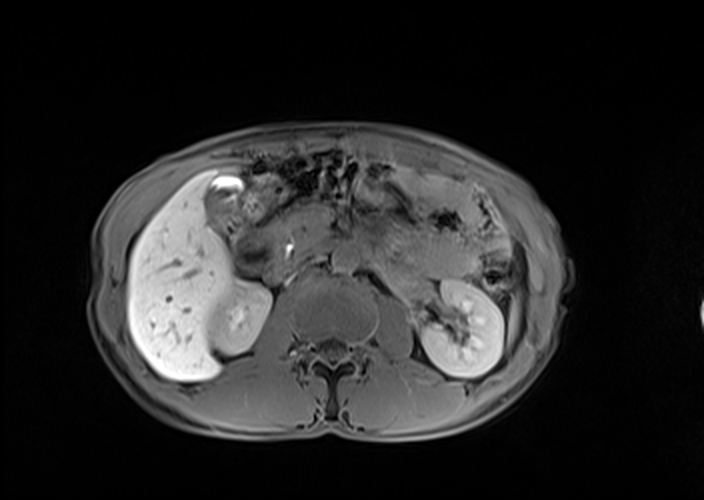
Gadoxetic acid (Gd-EOB-DTPA) enhanced liver MRI, hepatobiliary phase, transverse slice.
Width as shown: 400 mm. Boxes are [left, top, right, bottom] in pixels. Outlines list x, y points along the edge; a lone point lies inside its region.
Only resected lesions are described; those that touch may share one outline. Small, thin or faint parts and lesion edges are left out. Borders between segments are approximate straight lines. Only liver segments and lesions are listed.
S5: [130, 176, 229, 295]. S6 occupies [128, 290, 225, 379].